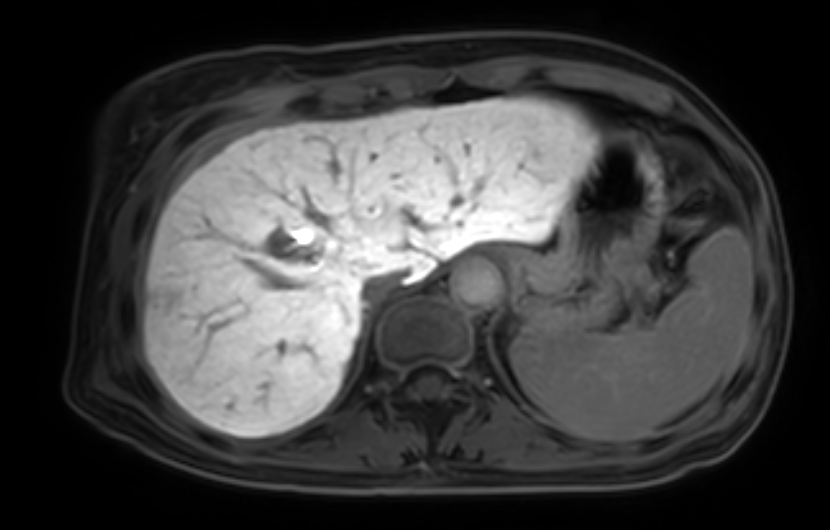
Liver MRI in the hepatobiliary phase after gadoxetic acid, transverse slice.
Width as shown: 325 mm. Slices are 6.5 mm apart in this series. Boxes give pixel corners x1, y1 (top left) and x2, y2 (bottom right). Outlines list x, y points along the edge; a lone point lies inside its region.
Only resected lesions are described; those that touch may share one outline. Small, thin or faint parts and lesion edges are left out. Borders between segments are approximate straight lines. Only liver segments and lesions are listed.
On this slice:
- Segment I: outline 402,244 422,249 434,256 437,259 434,268 421,279 414,281 398,272 376,274 373,267 374,256 386,248
- Segment II: outline 496,98 532,98 567,106 595,136 593,157 549,232 531,242 479,241 441,259 404,243 397,112
- Segment IV: outline 394,112 404,239 374,255 227,150 263,129
- Segment VII: outline 148,274 267,285 362,285 359,327 336,392 312,417 267,435 236,435 203,422 174,398 147,355
- Segment VIII: outline 226,149 309,209 288,238 291,253 307,255 316,235 331,225 373,255 375,274 362,284 267,284 148,273 156,231 171,198